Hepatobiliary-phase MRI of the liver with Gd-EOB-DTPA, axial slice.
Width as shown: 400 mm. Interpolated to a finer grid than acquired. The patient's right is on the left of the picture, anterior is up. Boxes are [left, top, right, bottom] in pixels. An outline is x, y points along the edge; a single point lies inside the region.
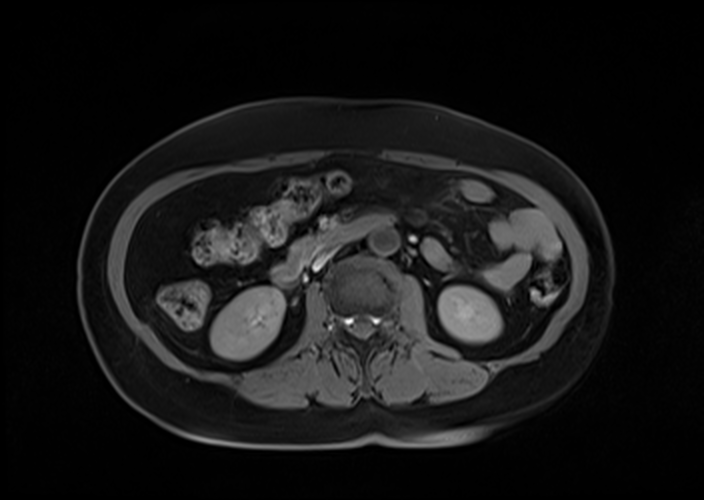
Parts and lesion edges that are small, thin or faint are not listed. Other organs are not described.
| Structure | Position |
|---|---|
| right back muscle group (paraspinal) | outline 312,346 329,352 327,361 332,368 332,354 341,354 353,364 355,393 347,407 326,405 311,395 297,407 282,407 258,399 252,393 250,382 254,378 299,362 |
| left back muscle group (paraspinal) | outline 394,348 404,354 417,350 436,364 469,368 481,376 481,387 477,393 470,393 463,399 441,403 436,403 429,395 420,395 409,403 386,403 374,387 372,364 |